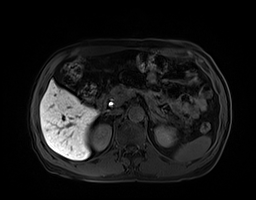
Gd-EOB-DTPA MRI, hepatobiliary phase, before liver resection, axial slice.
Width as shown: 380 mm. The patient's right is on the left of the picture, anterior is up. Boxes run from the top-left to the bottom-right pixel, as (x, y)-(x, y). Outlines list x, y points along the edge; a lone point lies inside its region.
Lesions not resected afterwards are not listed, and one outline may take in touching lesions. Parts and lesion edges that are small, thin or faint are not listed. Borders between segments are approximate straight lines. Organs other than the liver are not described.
{"Couinaud segment V": "outline (52, 80) (59, 89) (68, 92) (75, 97) (82, 105) (93, 109) (96, 112) (96, 114) (89, 123) (42, 130) (40, 118) (40, 104) (48, 88) (50, 81)", "Couinaud segment VI": "outline (86, 124) (88, 124) (88, 125) (85, 132) (85, 145) (89, 153) (83, 159) (72, 159) (55, 151) (49, 146) (43, 133) (43, 131)"}